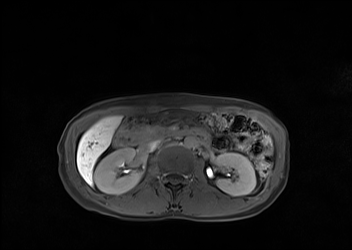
Gd-EOB-DTPA MRI, hepatobiliary phase, before liver resection, axial image.
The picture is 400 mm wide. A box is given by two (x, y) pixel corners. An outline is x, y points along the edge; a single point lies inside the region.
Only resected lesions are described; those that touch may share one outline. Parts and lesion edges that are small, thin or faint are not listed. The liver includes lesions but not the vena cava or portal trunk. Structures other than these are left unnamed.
Liver: outline (111, 115) (122, 115) (122, 118) (114, 129) (110, 143) (99, 154) (92, 166) (92, 186) (90, 186) (79, 172) (77, 166) (79, 144) (85, 133) (96, 122). The right paraspinal musculature lies at (106, 188)-(170, 212). The left paraspinal musculature occupies (176, 190)-(243, 215).
No resected lesion lies on this slice.